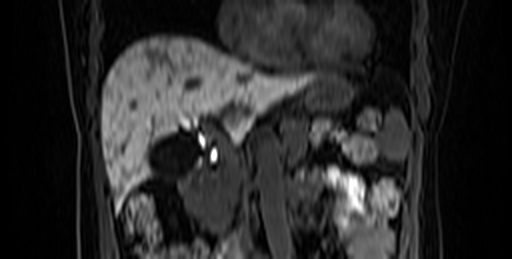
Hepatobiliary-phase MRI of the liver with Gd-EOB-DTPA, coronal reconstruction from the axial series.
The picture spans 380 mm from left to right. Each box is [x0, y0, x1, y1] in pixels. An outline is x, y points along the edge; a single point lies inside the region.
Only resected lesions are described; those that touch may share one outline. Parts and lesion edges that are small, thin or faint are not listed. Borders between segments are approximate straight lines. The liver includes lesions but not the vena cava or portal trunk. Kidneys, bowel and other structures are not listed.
{"liver": "outline 157,33 204,41 227,58 249,66 253,74 313,76 292,94 284,94 259,110 238,143 230,138 219,111 183,118 176,131 149,145 145,153 149,175 118,196 104,159 102,95 118,58 135,41", "spleen": "[384, 111, 407, 159]"}